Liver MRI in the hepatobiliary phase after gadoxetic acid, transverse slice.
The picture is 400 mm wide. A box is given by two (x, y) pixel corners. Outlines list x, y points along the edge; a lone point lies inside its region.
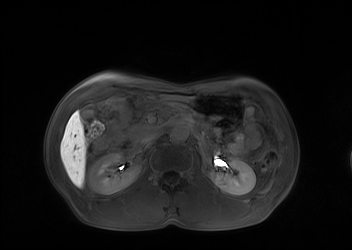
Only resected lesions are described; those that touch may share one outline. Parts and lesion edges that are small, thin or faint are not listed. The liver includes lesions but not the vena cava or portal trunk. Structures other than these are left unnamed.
Located structures:
- Liver: outline (77, 111) (84, 138) (84, 177) (81, 186) (77, 186) (68, 175) (62, 162) (60, 145) (66, 126) (71, 116)
- Right paraspinal muscle group (erector spinae): (146, 206)
- Left paraspinal muscle group (erector spinae): outline (190, 187) (195, 187) (200, 189) (201, 191) (217, 196) (242, 200) (247, 204) (248, 208) (242, 215) (225, 222) (202, 223) (201, 221) (187, 221) (180, 216) (179, 208) (175, 201) (175, 195) (177, 192) (186, 192)
No resected lesion lies on this slice.